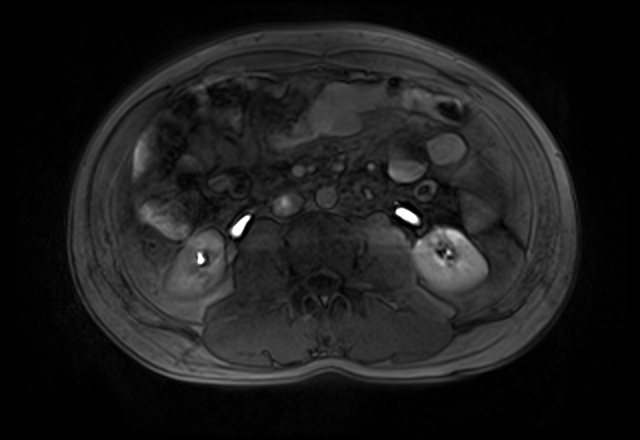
Liver MRI in the hepatobiliary phase after gadoxetic acid, axial slice.
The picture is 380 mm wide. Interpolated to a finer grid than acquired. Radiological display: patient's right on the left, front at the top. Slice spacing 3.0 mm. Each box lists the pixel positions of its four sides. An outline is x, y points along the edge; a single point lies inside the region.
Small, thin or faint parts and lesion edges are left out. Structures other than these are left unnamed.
The spleen is seen at outline (466, 194) (471, 194) (480, 202) (495, 208) (497, 212) (495, 221) (488, 223) (487, 227) (479, 231) (466, 227) (464, 212) (460, 207) (460, 200). Right paraspinal musculature: outline (284, 308) (291, 310) (292, 322) (304, 314) (319, 320) (319, 339) (315, 340) (319, 347) (311, 352) (311, 361) (240, 365) (239, 361) (216, 355) (206, 345) (206, 330) (218, 318) (249, 318). The left paraspinal musculature lies at outline (370, 302) (383, 302) (386, 308) (396, 312) (415, 312) (451, 324) (453, 337) (431, 357) (356, 359) (341, 341) (334, 339) (332, 328) (342, 312) (363, 316).